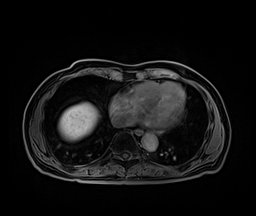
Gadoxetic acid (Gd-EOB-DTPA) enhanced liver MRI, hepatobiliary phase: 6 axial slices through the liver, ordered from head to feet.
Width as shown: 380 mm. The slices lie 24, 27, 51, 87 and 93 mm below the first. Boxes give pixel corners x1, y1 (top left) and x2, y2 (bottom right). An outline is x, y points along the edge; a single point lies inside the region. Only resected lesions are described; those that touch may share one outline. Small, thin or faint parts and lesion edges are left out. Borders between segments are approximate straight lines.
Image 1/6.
Seen here: S7 and S8.
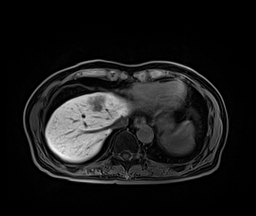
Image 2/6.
Seen here: S2, S4, S7 and S8. Lesion at x1=86 y1=95 x2=105 y2=111, lying in S4, longest diameter 31 mm here, hypointense relative to the liver.
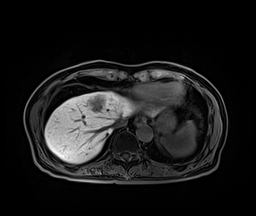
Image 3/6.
Seen here: S2, S4, S7 and S8. Lesion at x1=86 y1=94 x2=105 y2=112, located in S4, partly also S8, 33 mm across on this slice, hypointense to the surrounding liver.
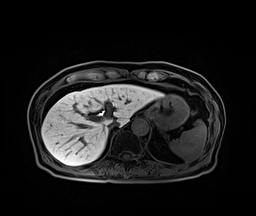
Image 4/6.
Seen here: S1, S2, S4, S5 and S6.
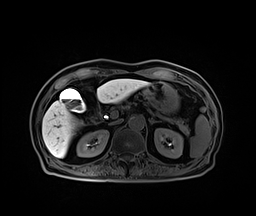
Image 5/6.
Seen here: S3, S5 and S6.
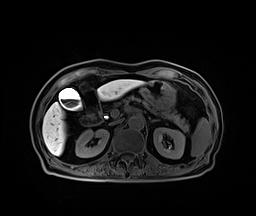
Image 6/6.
Seen here: S3, S5 and S6.
Summary: lesion in S4, up to 33 mm across; later resected. Pathology after resection: hepatocellular carcinoma.